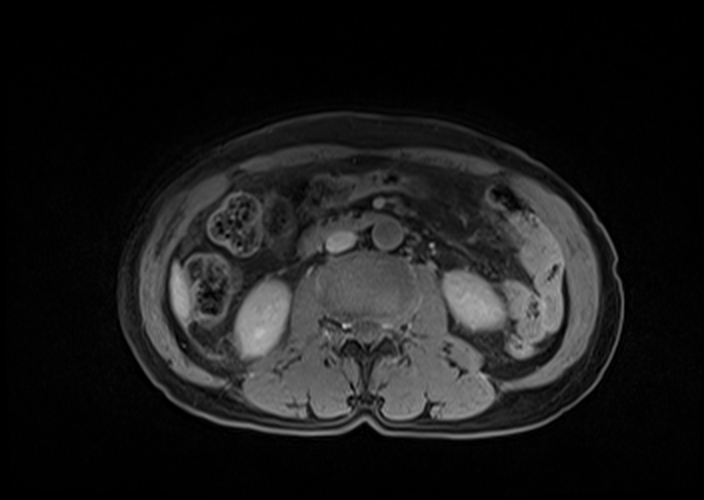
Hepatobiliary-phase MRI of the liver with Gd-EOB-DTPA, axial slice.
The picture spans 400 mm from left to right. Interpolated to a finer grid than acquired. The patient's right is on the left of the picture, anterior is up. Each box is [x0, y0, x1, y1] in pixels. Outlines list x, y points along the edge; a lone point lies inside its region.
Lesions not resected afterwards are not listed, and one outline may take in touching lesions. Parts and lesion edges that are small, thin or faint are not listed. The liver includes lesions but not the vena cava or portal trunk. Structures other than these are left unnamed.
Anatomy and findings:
- Liver: (180, 303)
- Right paraspinal musculature: [244, 350, 355, 415]
- Left paraspinal musculature: [374, 344, 493, 417]
This slice passes through no resected lesion.